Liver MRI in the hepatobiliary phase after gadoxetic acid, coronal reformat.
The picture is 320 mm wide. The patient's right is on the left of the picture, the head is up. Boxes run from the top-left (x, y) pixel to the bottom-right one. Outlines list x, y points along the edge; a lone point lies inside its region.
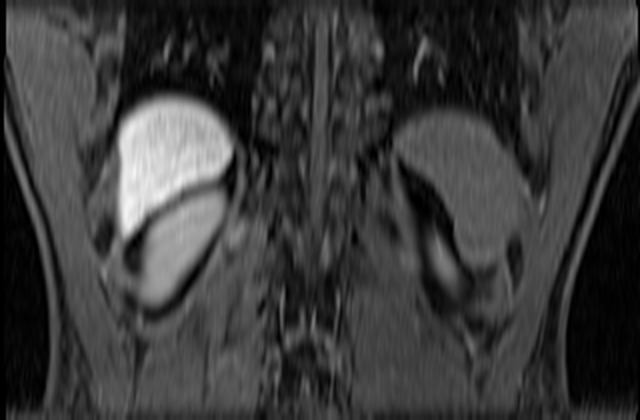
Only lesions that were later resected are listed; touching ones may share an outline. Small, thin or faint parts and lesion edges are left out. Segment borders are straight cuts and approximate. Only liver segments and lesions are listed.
Segment VI is seen at (135, 197). Segment VII: (171, 141).
No lesion that was later resected is cut by this slice.